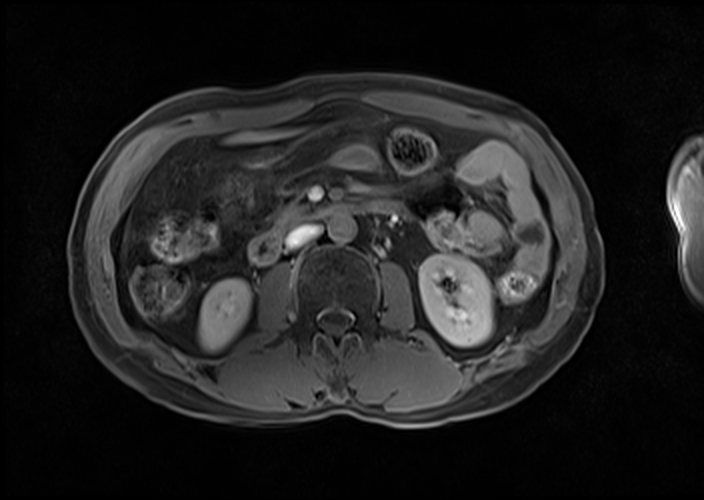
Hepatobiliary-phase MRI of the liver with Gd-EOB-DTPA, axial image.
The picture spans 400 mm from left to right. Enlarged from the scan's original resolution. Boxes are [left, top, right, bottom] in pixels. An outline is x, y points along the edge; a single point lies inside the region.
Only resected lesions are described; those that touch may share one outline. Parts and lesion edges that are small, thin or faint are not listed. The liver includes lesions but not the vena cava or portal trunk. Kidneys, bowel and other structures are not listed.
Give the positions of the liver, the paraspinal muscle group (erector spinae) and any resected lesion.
The liver lies at [224, 130, 299, 143]. The right paraspinal muscle group (erector spinae) is seen at [216, 346, 325, 407]. The left paraspinal muscle group (erector spinae) occupies [342, 344, 459, 411].